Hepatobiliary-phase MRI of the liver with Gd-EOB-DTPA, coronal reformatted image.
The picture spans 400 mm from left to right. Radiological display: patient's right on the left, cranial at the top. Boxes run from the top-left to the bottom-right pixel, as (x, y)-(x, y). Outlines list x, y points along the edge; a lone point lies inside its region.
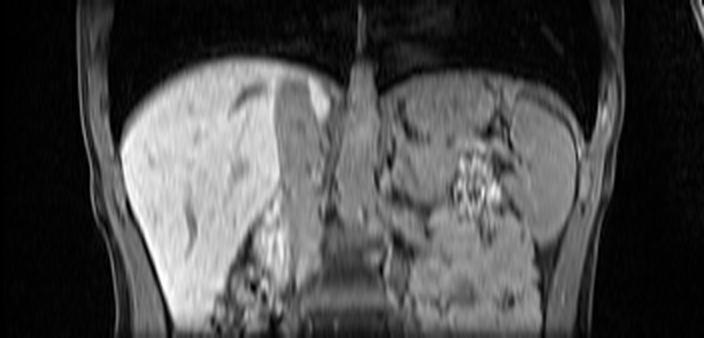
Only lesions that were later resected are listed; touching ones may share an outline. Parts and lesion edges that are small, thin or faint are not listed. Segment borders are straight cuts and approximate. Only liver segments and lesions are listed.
Segment I is seen at outline (309, 74) (316, 74) (321, 80) (321, 88) (325, 91) (329, 101) (329, 109) (325, 120) (318, 120) (310, 104). Segment V is seen at outline (124, 143) (267, 143) (265, 199) (231, 260) (223, 294) (215, 297) (217, 310) (205, 326) (176, 331) (154, 254) (130, 204) (122, 167). Segment VI lies at outline (275, 142) (277, 143) (277, 151) (279, 154) (279, 183) (275, 186) (273, 194) (274, 195) (282, 195) (283, 199) (282, 200) (267, 200) (266, 199) (266, 149) (268, 146) (268, 143) (274, 143). Segment VII is seen at outline (226, 58) (258, 58) (261, 63) (276, 63) (283, 70) (285, 83) (277, 85) (273, 135) (266, 130) (266, 122) (256, 114) (260, 104) (256, 96) (246, 89) (226, 88) (228, 80) (236, 77) (236, 70) (226, 67). Segment VIII is seen at outline (213, 58) (225, 58) (225, 67) (235, 70) (227, 90) (246, 90) (259, 101) (255, 114) (267, 132) (275, 132) (274, 142) (124, 142) (134, 112) (151, 95).
No resected lesion lies on this slice.